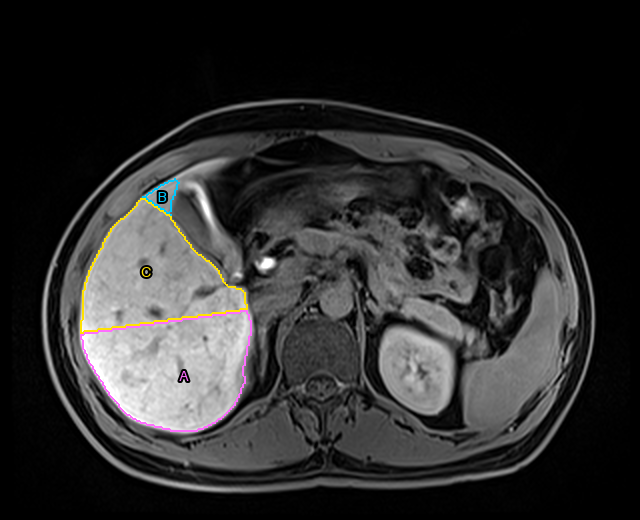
Liver MRI in the hepatobiliary phase after gadoxetic acid, axial image, with lettered outlines.
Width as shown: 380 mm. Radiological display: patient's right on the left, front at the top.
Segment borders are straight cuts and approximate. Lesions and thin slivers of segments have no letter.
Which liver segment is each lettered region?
A: Couinaud segment VI
B: Couinaud segment IV
C: Couinaud segment V